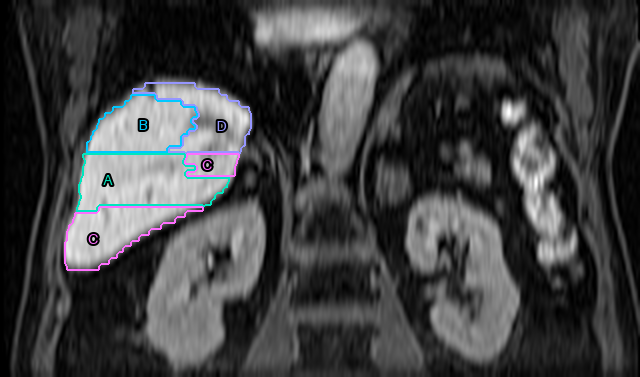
Gd-EOB-DTPA MRI, hepatobiliary phase, before liver resection, coronal reconstruction from the axial series, with lettered outlines.
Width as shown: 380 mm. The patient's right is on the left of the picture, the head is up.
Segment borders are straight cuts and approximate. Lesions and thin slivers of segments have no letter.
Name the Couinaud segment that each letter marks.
A: Couinaud segment V
B: Couinaud segment VIII
C: Couinaud segment VI
D: Couinaud segment VII